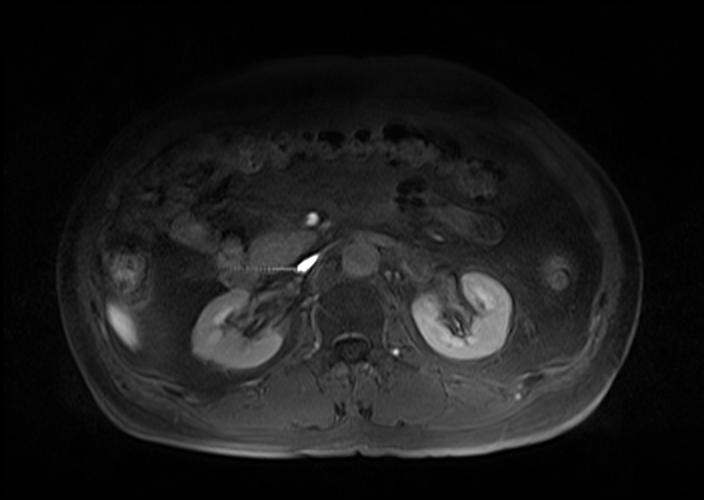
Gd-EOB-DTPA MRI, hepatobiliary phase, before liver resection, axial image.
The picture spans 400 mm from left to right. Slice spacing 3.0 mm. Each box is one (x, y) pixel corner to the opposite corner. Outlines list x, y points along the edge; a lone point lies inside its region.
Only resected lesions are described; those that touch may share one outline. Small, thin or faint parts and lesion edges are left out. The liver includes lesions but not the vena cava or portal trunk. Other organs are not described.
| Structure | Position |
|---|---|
| liver | outline 106,302 119,302 127,306 127,315 135,320 137,349 128,349 112,327 106,315 |
| right paraspinal muscle group (erector spinae) | (290, 401) |
| left paraspinal muscle group (erector spinae) | (417, 398) |
This slice passes through no resected lesion.